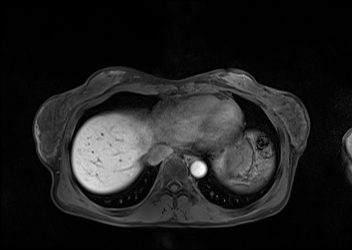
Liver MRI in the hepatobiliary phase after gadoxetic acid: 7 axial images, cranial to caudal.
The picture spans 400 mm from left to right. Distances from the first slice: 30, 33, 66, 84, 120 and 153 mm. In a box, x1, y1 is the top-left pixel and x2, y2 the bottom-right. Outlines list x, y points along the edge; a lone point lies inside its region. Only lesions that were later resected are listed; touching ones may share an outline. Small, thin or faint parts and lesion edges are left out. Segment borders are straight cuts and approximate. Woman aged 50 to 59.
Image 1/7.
Cuts segments 4, 7 and 8.
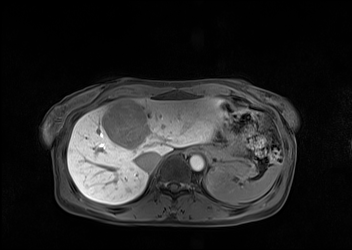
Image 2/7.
Cuts segments 1, 2, 4, 7 and 8. Hepatic lesion at x1=102 y1=100 x2=152 y2=149, lying in segment 4, measuring 60 mm on this slice, darker than the surrounding parenchyma.
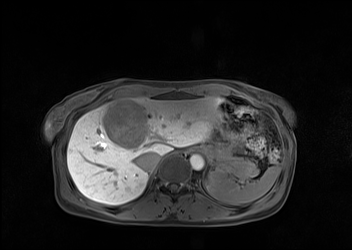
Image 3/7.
Cuts segments 1, 2, 4, 7 and 8. Hepatic lesion at x1=103 y1=99 x2=148 y2=148, lying in segment 4, longest diameter 58 mm here, hypointense relative to the liver.
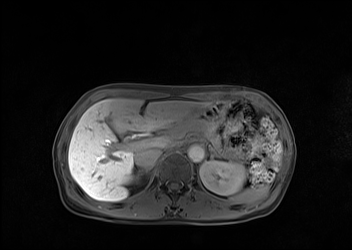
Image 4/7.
Cuts segments 3, 4, 5 and 6.
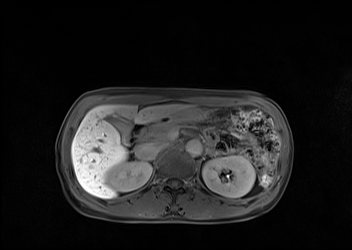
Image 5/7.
Cuts segments 3, 4, 5 and 6.
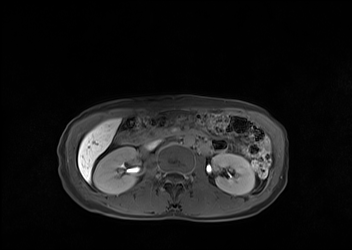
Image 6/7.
Cuts the liver.
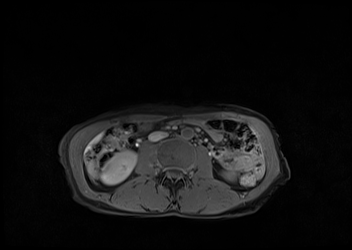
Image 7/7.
Cuts the liver.
Summary: hepatic lesion in segment 4, up to 60 mm across; later resected. Pathology after resection: hepatocellular carcinoma.